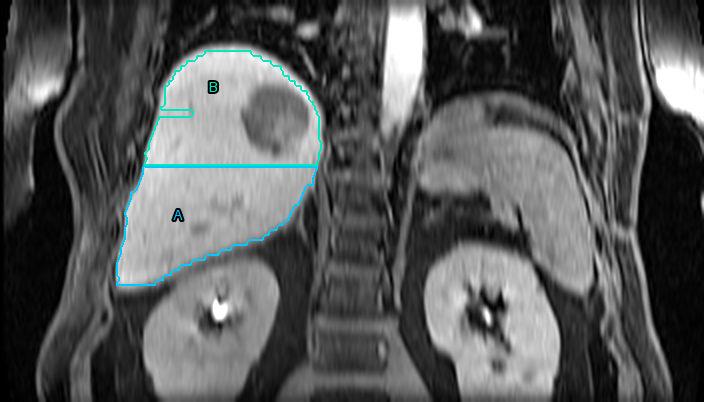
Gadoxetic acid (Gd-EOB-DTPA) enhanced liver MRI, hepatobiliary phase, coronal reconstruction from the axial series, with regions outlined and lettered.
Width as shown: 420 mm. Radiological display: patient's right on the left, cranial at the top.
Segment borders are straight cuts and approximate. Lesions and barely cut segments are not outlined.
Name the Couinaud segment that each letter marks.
A: segment VI
B: segment VII